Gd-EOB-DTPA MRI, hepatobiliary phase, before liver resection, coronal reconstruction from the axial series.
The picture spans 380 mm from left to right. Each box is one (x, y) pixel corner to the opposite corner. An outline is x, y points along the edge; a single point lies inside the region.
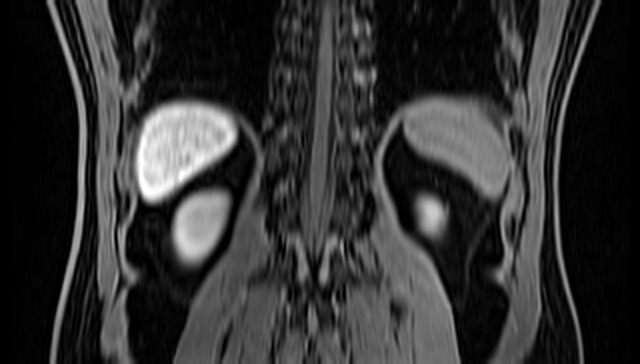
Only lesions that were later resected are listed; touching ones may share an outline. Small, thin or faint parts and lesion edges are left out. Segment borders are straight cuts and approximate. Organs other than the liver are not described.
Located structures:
- Segment VI: outline 138,162 207,162 207,165 156,201 149,201 138,180
- Segment VII: outline 171,101 202,101 205,106 216,106 219,111 224,111 233,127 233,140 227,150 214,161 138,161 144,122 159,106 168,106
This slice passes through no resected lesion.